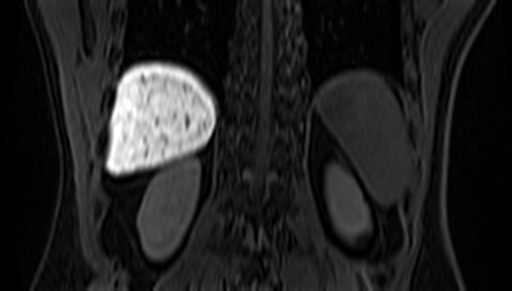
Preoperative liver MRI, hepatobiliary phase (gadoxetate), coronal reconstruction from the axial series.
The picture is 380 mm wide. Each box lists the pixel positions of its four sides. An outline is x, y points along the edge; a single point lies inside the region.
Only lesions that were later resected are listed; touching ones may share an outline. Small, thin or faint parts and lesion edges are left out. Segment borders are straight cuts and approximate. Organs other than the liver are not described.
{"segment VI": "(142, 135)", "segment VII": "(146, 84)"}
No lesion that was later resected is cut by this slice.